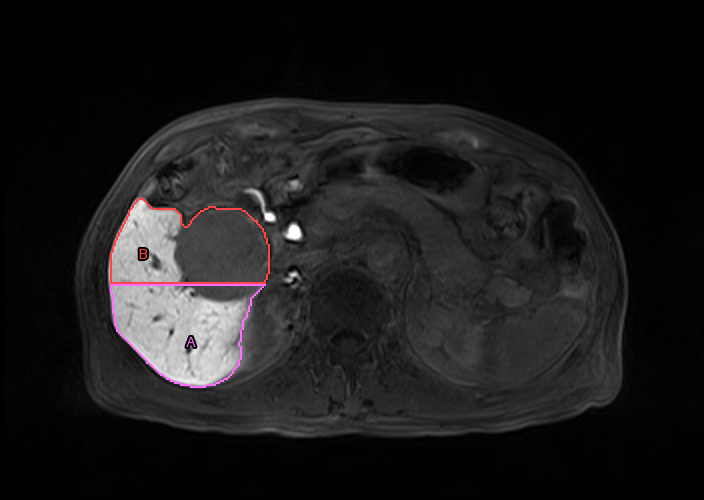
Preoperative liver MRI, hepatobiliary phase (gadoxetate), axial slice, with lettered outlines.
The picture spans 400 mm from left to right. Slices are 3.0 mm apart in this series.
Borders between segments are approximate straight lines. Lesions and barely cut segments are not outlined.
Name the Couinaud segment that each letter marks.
A: Couinaud segment VI
B: Couinaud segment V